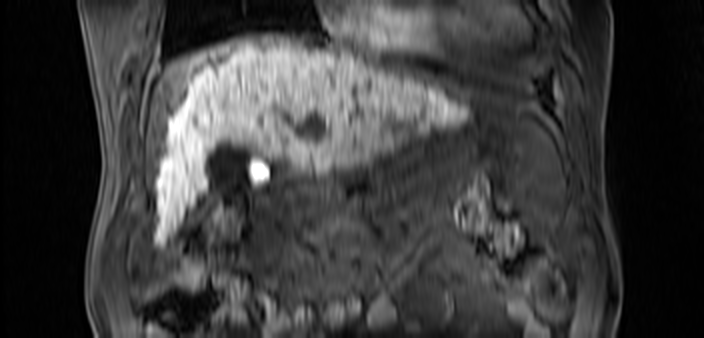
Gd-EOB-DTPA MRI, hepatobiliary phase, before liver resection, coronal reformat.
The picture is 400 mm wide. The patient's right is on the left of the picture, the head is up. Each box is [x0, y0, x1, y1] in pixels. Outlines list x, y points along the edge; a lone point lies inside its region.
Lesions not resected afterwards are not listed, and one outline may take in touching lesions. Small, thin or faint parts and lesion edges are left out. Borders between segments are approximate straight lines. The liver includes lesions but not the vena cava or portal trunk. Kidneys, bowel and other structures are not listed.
The liver lies at outline 246,48 358,53 367,69 390,69 441,85 449,95 470,95 475,120 462,131 403,136 390,152 377,152 374,163 340,173 297,173 276,157 250,157 246,147 217,147 205,154 207,194 195,196 169,246 155,247 156,180 168,151 168,117 195,74 220,69. Spleen: outline 535,127 555,143 553,151 565,175 565,194 560,205 533,205 532,194 516,194 516,180 520,178 518,165 522,162 522,149 516,138 524,137.
This slice passes through no resected lesion.